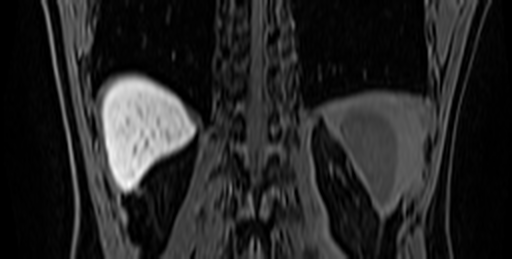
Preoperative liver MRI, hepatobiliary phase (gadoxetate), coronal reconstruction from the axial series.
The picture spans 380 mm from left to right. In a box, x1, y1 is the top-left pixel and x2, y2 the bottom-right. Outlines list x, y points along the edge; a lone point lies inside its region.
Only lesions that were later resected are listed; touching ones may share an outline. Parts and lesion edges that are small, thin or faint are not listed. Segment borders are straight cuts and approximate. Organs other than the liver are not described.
{"S6": "outline 103,117 191,117 195,122 195,136 184,141 182,149 155,157 141,175 135,189 129,189 124,193 114,184 110,167 106,164 108,150 102,128", "S7": "outline 115,77 152,77 161,89 170,89 176,93 183,102 185,112 191,116 101,117 100,98 110,91 106,86"}
No resected lesion lies on this slice.